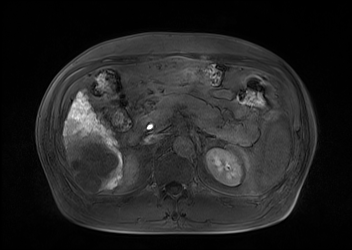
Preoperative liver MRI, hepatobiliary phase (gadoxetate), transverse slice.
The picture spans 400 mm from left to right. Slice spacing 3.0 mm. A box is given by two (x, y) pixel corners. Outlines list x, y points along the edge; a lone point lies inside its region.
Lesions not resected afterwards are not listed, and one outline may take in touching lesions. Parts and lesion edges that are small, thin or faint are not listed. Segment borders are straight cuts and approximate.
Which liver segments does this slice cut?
Segments 5 and 6.
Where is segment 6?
Outline (66, 145) (114, 145) (122, 156) (122, 176) (115, 187) (106, 188) (96, 192) (88, 192) (80, 187) (70, 164).
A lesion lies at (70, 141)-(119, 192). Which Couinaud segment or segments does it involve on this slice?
Segment 6.
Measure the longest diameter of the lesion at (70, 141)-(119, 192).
About 61 mm.
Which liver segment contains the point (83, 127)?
Segment 5.
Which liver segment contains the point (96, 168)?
Segment 6.
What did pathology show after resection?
Hepatocellular carcinoma.